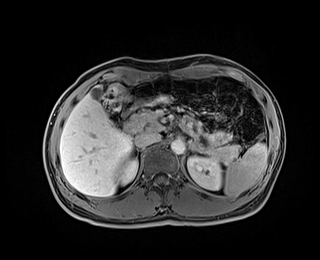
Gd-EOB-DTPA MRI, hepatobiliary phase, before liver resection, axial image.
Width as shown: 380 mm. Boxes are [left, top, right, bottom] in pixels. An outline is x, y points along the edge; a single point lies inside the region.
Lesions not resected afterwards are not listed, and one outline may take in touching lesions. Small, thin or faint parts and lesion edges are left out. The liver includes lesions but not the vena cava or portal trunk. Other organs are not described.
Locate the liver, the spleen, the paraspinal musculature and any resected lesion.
The liver lies at [60, 93, 132, 196]. The spleen lies at [226, 145, 266, 195]. Right paraspinal musculature: [97, 188, 161, 216]. Left paraspinal musculature: [165, 190, 227, 215].